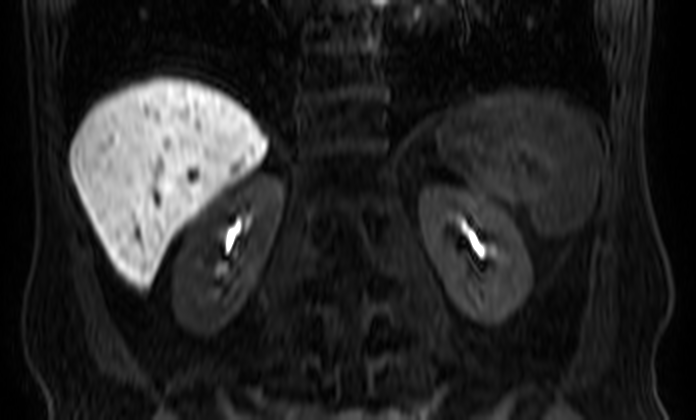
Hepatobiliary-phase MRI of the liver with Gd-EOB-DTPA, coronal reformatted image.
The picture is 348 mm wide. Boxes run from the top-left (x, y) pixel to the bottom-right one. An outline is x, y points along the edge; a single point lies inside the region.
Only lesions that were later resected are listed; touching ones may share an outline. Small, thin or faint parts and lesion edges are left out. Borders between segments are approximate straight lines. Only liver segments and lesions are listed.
Segment VI lies at outline 71,148 263,148 263,162 238,183 211,195 197,218 173,233 151,286 141,295 118,274 90,226 90,209 82,206 70,170. Segment VII lies at (72, 76) to (265, 147).
This slice passes through no resected lesion.